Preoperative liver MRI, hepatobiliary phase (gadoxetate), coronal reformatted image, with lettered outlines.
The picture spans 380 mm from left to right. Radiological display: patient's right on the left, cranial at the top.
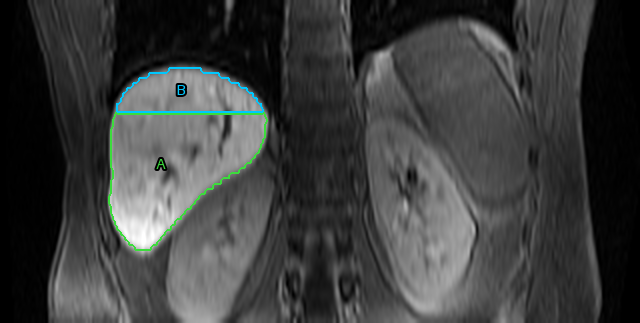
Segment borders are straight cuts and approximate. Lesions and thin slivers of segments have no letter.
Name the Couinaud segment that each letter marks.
A: segment VI (right posterior section, inferior)
B: segment VII (right posterior section, superior)